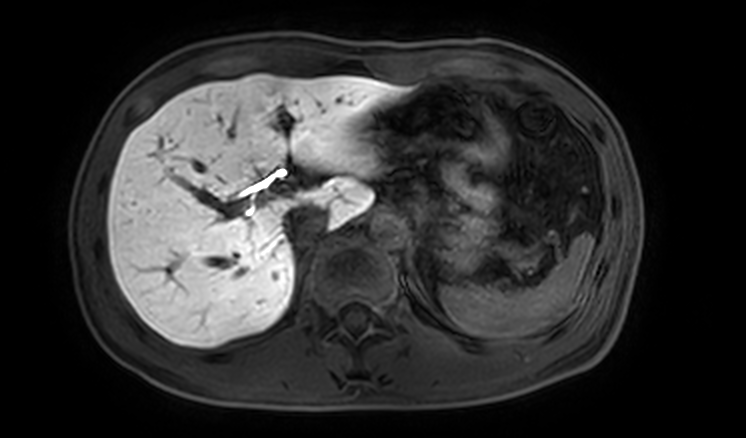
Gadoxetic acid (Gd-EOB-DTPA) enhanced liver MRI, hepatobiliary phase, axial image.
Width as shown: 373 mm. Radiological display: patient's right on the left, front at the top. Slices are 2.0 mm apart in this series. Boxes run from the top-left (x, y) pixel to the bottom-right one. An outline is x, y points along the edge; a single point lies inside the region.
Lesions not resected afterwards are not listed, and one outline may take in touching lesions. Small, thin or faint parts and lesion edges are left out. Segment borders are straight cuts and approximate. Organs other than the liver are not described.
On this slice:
- Segment 1: (342, 199)
- Segment 3: (332, 114)
- Segment 4: (242, 119)
- Segment 5: (157, 222)
- Segment 6: (200, 305)
This slice passes through no resected lesion.